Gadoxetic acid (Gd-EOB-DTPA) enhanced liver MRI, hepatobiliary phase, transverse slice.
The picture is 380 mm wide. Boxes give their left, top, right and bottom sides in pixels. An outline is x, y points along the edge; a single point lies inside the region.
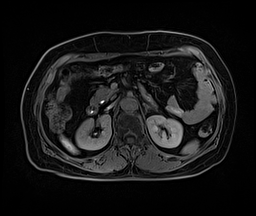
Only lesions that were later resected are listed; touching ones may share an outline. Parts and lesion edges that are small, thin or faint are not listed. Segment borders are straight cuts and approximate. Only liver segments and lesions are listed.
Segment VI occupies outline (63, 139) (66, 140) (69, 143) (70, 143) (74, 147) (74, 148) (75, 149) (75, 152) (73, 152) (72, 151) (69, 150) (65, 146) (65, 145) (63, 143) (63, 142) (62, 141) (62, 140).
This slice passes through no resected lesion.